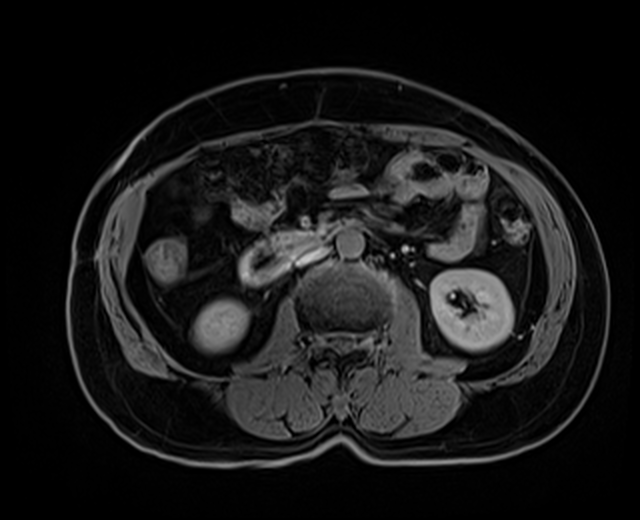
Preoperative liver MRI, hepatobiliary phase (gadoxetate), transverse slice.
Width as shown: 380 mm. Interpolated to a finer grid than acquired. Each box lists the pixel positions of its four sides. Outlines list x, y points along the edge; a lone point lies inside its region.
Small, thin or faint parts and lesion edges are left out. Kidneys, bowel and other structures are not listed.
The right paraspinal musculature occupies left=226, top=368, right=335, bottom=439. The left paraspinal musculature lies at left=350, top=368, right=459, bottom=437.